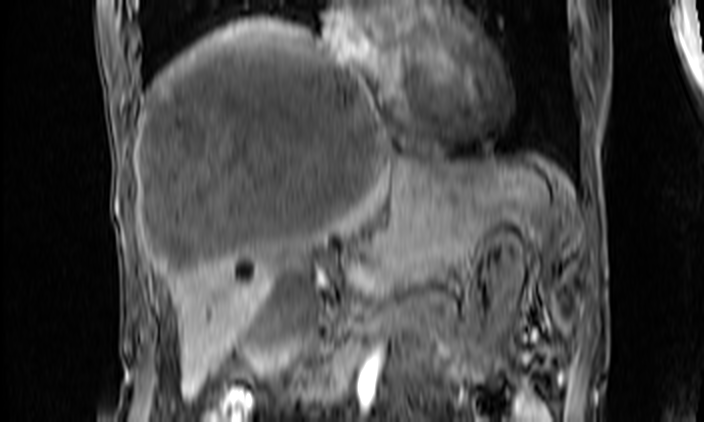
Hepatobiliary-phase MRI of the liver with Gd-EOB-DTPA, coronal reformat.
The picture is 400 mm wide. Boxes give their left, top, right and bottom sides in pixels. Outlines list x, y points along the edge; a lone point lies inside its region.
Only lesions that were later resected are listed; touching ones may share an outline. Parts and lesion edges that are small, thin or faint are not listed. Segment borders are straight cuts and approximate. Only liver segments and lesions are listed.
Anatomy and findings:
- Segment 1: (362, 276)
- Segment 2: (428, 210)
- Segment 3: (395, 269)
- Segment 4: (361, 174)
- Segment 5: (213, 310)
- Segment 8: (233, 160)
- Liver lesion: left=138, top=26, right=385, bottom=279; in segment 8, extending into segment 4; 159 mm across on this slice; hypointense relative to the liver